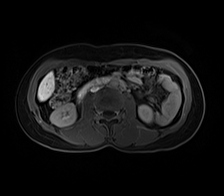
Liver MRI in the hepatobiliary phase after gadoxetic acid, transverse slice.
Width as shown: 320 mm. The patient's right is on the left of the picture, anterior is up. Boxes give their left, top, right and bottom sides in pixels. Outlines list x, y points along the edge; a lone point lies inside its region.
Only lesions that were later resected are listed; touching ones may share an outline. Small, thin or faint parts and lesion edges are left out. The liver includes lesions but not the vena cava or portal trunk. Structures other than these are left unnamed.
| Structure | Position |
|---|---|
| liver | outline (50, 72) (53, 75) (53, 89) (47, 98) (41, 100) (38, 96) (39, 86) (43, 79) |
| right paraspinal muscle group (erector spinae) | outline (82, 123) (91, 123) (92, 126) (96, 130) (98, 128) (98, 125) (101, 125) (106, 131) (106, 134) (103, 138) (104, 140) (96, 145) (90, 145) (84, 140) (80, 143) (75, 143) (61, 134) (62, 130) (70, 129) |
| left paraspinal muscle group (erector spinae) | outline (122, 122) (129, 123) (134, 125) (135, 127) (140, 127) (150, 131) (155, 131) (158, 134) (154, 139) (144, 143) (133, 142) (128, 145) (118, 144) (115, 141) (116, 134) (112, 129) (112, 125) (114, 123) (118, 125) |